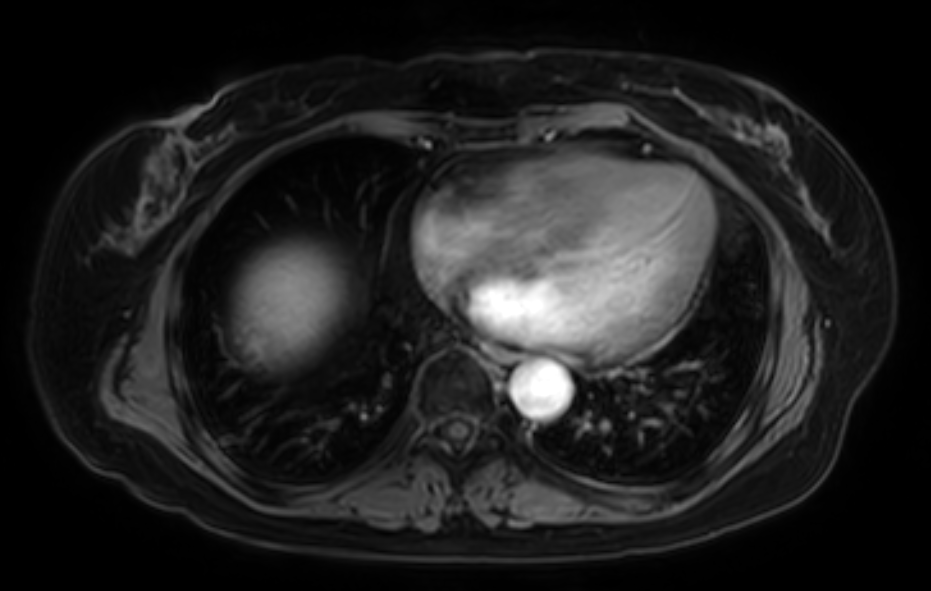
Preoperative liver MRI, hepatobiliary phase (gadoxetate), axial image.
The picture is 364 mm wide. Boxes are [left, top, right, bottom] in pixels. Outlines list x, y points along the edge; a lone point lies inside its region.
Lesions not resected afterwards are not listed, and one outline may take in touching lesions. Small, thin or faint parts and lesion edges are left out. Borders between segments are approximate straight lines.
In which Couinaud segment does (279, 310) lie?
Segment VIII.
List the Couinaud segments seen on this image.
Segments IV, VII and VIII.